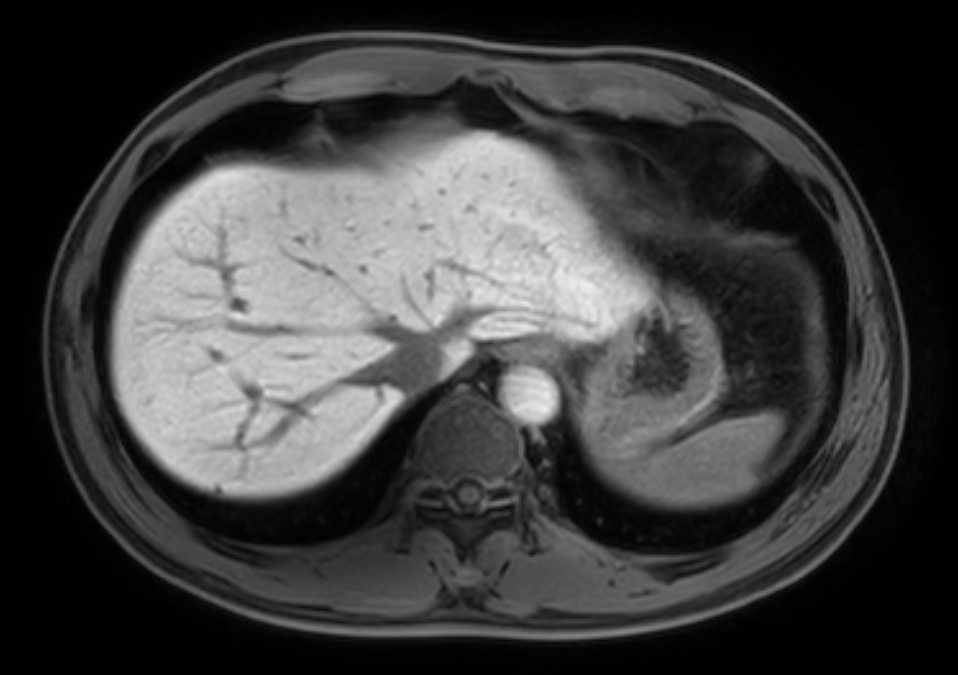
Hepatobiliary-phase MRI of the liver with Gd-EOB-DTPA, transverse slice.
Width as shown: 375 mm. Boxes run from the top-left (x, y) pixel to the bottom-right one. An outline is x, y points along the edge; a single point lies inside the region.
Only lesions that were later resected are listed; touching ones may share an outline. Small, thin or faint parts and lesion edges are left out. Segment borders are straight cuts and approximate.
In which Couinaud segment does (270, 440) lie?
Segment 7.
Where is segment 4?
Outline 241,164 362,167 410,329 387,326 188,186 208,172.
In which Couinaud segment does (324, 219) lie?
Segment 4.
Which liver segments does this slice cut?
Segments 1, 2, 4, 7 and 8.
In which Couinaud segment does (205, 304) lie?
Segment 8.